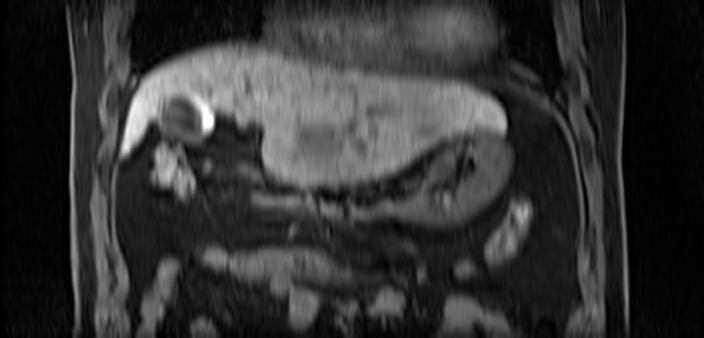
Preoperative liver MRI, hepatobiliary phase (gadoxetate), coronal reconstruction from the axial series.
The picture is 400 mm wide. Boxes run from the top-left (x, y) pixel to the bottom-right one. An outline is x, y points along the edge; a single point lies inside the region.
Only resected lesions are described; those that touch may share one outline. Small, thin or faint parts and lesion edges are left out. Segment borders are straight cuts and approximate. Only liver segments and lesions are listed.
S2 is seen at outline 306,69 320,69 323,74 378,74 381,79 442,79 445,85 473,85 475,90 492,95 503,115 266,115 275,106 284,106 288,96 302,88. S3: outline 263,116 503,116 507,125 504,131 469,131 466,136 453,136 450,142 438,142 430,152 413,157 398,173 381,173 378,179 354,179 352,184 283,184 264,167 264,138 260,125. S4: outline 206,48 282,53 291,63 303,64 303,83 287,96 284,105 267,110 258,126 239,126 230,115 221,115 214,99 160,99 174,88 174,58 188,58. S5: outline 128,116 145,116 145,130 141,133 139,141 135,143 134,147 131,147 128,152 121,152 120,149 124,141 124,128. S8 lies at outline 173,58 173,88 166,94 161,94 158,100 153,99 151,104 145,107 145,115 128,115 130,101 138,85 142,85 145,79 157,69 162,69 165,63 170,63. The liver lesion occupies outline 303,121 322,121 325,127 332,127 335,141 331,146 343,149 339,157 330,157 328,152 323,152 321,157 314,157 312,152 303,152 294,135, in S3, 30 mm across on this slice, hypointense relative to the liver.